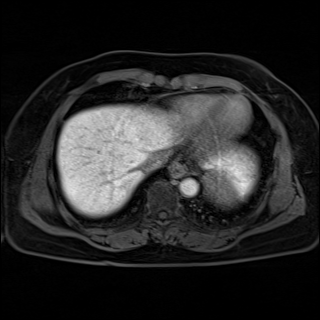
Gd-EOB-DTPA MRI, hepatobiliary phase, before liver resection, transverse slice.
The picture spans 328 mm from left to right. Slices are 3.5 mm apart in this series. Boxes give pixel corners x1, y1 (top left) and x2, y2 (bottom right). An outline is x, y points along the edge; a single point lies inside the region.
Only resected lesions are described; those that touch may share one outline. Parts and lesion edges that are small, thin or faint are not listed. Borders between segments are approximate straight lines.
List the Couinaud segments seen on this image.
Couinaud segments II, IV, VII and VIII.
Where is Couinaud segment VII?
Outline 139,168 144,172 144,178 123,207 107,216 87,216 78,212 73,209 62,191 63,183.
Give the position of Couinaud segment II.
Box x1=158 y1=109 x2=181 y2=148 and outline 235,149 252,153 259,162 259,172 247,193 243,196 237,192 236,186 231,179 217,167 204,168 202,166 202,164 207,160.
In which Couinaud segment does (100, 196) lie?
Couinaud segment VII.
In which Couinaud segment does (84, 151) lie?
Couinaud segment VIII.